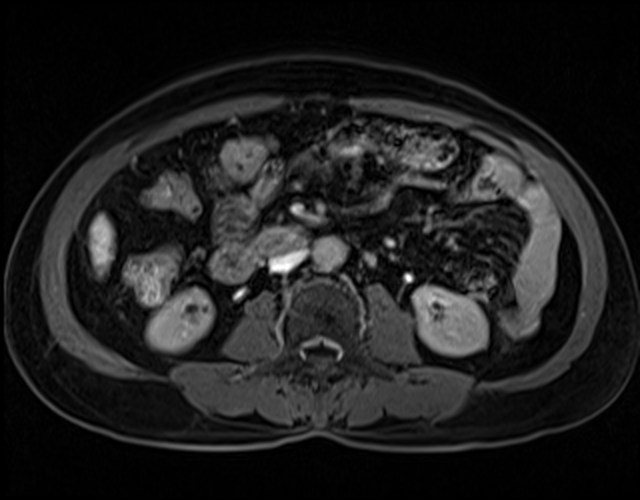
Preoperative liver MRI, hepatobiliary phase (gadoxetate), axial image.
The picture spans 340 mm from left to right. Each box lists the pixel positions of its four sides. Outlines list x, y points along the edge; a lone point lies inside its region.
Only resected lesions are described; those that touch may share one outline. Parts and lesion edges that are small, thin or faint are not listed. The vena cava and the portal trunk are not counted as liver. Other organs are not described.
The liver lies at outline (98, 218) (103, 218) (111, 230) (109, 257) (105, 261) (96, 261) (92, 249) (92, 226). The right back muscle group (paraspinal) lies at outline (194, 378) (209, 380) (218, 386) (277, 378) (288, 386) (307, 390) (311, 409) (305, 417) (292, 417) (289, 425) (266, 417) (257, 407) (241, 415) (224, 415) (188, 399) (184, 386). The left back muscle group (paraspinal) lies at outline (370, 376) (380, 382) (405, 376) (416, 386) (451, 378) (465, 384) (465, 399) (455, 411) (427, 417) (396, 417) (384, 407) (365, 425) (348, 425) (347, 415) (339, 421) (328, 415) (334, 384) (357, 378) (365, 388).